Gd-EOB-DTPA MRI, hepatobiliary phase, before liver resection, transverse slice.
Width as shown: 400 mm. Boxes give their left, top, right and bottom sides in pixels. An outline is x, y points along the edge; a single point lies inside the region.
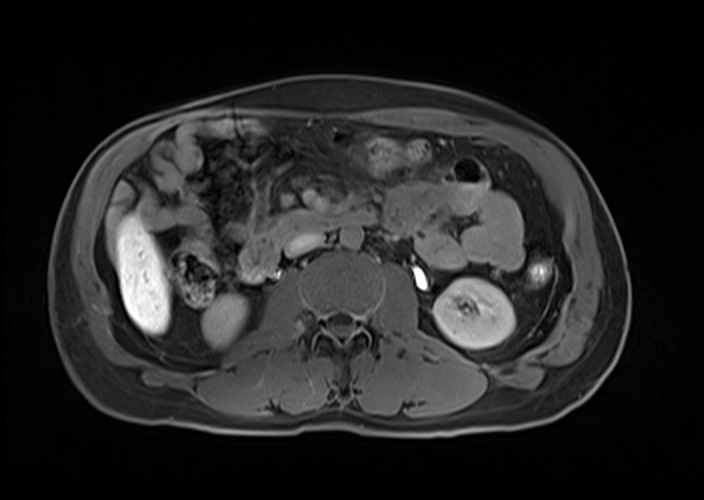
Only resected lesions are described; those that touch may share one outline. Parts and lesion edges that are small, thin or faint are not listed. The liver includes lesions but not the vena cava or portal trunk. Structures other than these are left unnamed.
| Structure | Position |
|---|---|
| liver | outline (126, 216) (139, 218) (165, 266) (171, 315) (163, 333) (144, 331) (130, 319) (122, 299) (116, 265) (116, 230) |
| right paraspinal muscle group (erector spinae) | outline (296, 350) (301, 352) (302, 360) (319, 354) (337, 362) (339, 379) (321, 407) (290, 413) (272, 405) (267, 408) (265, 417) (246, 417) (224, 413) (202, 399) (202, 386) (210, 378) (237, 370) (256, 358) |
| left paraspinal muscle group (erector spinae) | outline (386, 346) (415, 354) (424, 364) (471, 368) (483, 376) (487, 391) (473, 403) (437, 417) (412, 417) (408, 410) (423, 408) (423, 401) (406, 401) (395, 415) (370, 413) (358, 401) (352, 360) (360, 354) (379, 360) |